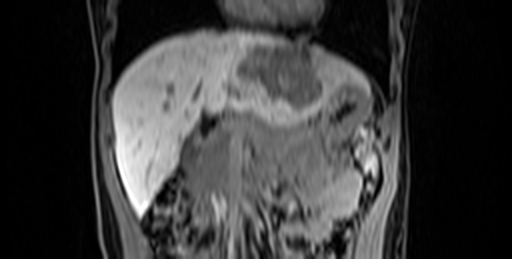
Liver MRI in the hepatobiliary phase after gadoxetic acid, coronal reformatted image.
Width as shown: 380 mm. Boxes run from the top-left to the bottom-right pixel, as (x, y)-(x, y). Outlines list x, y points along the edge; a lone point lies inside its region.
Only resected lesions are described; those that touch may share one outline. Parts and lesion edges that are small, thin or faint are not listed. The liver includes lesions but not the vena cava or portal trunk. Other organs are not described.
The liver lies at outline (179, 32) (266, 32) (287, 45) (319, 45) (351, 61) (367, 83) (364, 88) (341, 84) (317, 108) (311, 108) (305, 120) (295, 124) (272, 124) (258, 112) (236, 112) (234, 104) (217, 112) (201, 108) (179, 146) (171, 172) (159, 183) (143, 213) (138, 213) (128, 197) (116, 156) (114, 90) (136, 57). Liver lesion: outline (252, 45) (311, 45) (311, 59) (317, 65) (321, 82) (321, 95) (315, 108) (276, 108) (270, 104) (272, 98) (261, 92) (258, 84) (251, 84) (246, 76) (241, 76) (238, 65) (248, 59) (246, 49), longest diameter 67 mm here, hypointense relative to the liver.